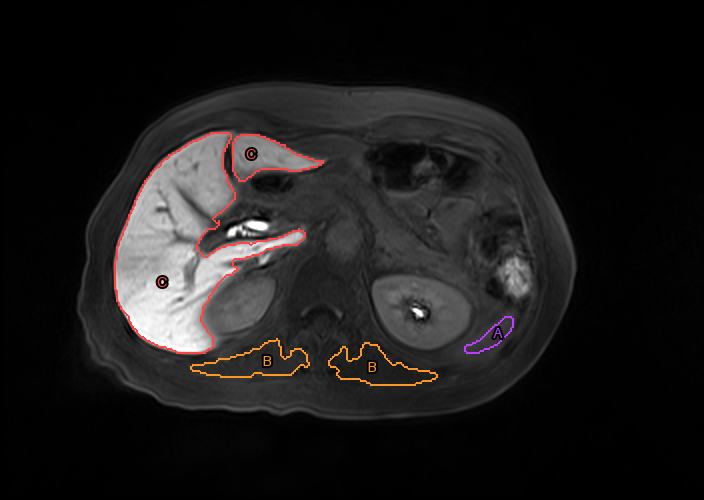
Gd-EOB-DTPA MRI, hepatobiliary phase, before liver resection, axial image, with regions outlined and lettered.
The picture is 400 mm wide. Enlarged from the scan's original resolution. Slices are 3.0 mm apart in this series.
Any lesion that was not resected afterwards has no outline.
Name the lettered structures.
A: spleen
B: paraspinal musculature
C: liver